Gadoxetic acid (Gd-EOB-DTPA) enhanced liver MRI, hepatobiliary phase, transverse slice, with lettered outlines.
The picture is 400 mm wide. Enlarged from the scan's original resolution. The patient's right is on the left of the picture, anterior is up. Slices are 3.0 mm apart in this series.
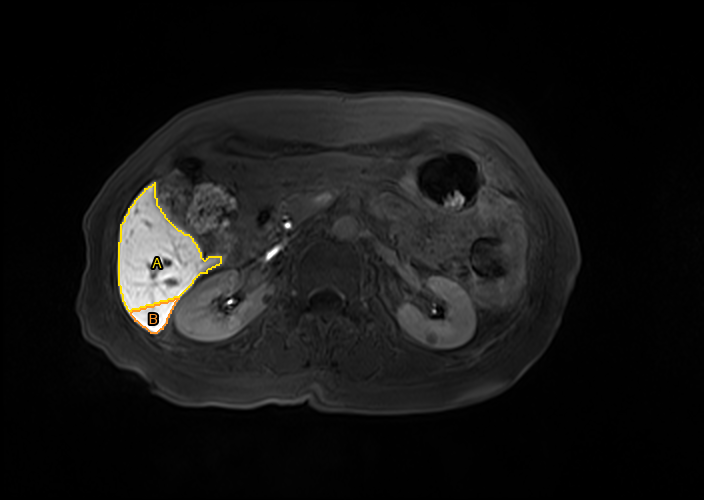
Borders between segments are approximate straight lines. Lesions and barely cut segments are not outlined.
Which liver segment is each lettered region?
A: Couinaud segment V
B: Couinaud segment VI